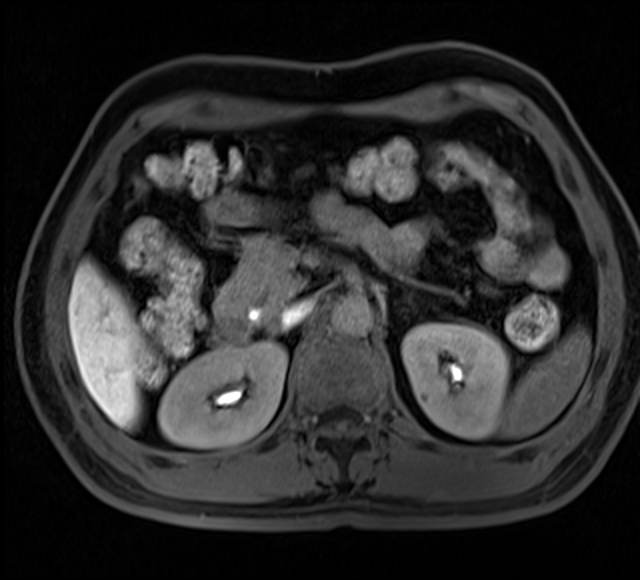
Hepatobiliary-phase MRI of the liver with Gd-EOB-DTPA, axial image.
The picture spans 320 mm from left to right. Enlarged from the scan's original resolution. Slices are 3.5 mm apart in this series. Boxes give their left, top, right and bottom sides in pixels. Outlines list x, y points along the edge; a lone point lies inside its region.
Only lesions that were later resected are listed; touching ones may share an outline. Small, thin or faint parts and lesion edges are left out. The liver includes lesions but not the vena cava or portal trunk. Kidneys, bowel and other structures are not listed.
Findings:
- Liver: left=68, top=264, right=137, bottom=425
- Spleen: outline (576, 332) (589, 338) (589, 355) (583, 375) (565, 405) (531, 433) (506, 433) (502, 424) (506, 423) (508, 402) (512, 401) (518, 382) (523, 382) (554, 353) (560, 342)
- Right back muscle group (paraspinal): left=154, top=440, right=335, bottom=503
- Left back muscle group (paraspinal): left=350, top=440, right=535, bottom=503
No resected lesion lies on this slice.